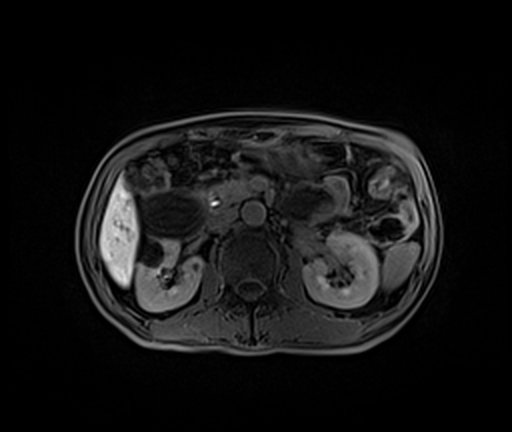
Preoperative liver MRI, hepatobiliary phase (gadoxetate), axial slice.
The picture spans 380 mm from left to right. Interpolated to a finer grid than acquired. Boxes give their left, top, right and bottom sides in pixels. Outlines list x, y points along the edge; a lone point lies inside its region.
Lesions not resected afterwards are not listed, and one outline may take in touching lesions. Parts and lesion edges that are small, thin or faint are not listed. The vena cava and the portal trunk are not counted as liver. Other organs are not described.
The liver lies at left=102, top=174, right=139, bottom=289. Spleen: left=384, top=244, right=417, bottom=287. The right paraspinal muscle group is seen at left=152, top=304, right=249, bottom=339. The left paraspinal muscle group lies at left=258, top=304, right=361, bottom=341.
No resected lesion lies on this slice.